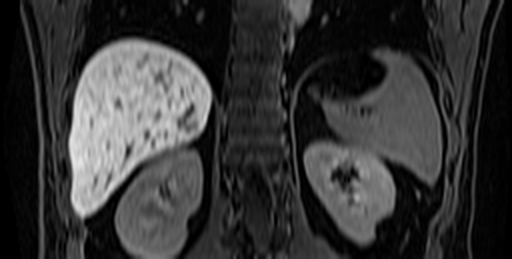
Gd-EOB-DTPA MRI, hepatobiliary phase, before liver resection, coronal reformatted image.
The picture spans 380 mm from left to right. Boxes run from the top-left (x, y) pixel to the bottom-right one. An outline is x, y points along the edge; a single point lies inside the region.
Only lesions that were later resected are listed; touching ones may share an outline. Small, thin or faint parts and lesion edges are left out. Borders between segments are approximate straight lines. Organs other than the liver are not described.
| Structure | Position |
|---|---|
| segment VI | outline 76,97 211,99 205,124 196,137 192,137 184,145 162,149 160,153 154,153 152,157 145,157 139,161 107,195 103,205 99,205 86,218 81,218 72,205 70,134 |
| segment VII | outline 115,40 152,40 155,45 163,45 165,49 181,53 203,74 211,96 76,96 80,78 88,61 106,45 112,45 |
| lesion | outline 185,121 198,121 201,132 196,137 187,137 186,130 182,128; lying in segment VI; 15 mm across on this slice; hypointense to the surrounding liver |